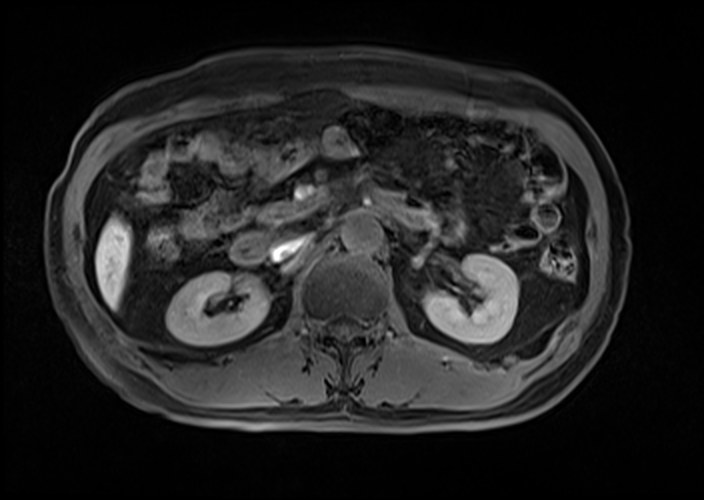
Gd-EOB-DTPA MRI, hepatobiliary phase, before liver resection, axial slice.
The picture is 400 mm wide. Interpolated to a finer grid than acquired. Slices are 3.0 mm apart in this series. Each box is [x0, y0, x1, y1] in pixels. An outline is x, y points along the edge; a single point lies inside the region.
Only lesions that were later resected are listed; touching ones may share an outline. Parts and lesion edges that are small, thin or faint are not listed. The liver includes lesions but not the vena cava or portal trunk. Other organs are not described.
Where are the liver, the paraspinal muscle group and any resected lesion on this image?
Liver: outline 112,212 121,212 133,232 131,259 117,309 108,307 96,281 96,244. The right paraspinal muscle group occupies outline 274,346 299,346 305,352 308,370 314,367 318,352 335,358 339,379 329,384 325,401 288,399 265,405 224,405 186,395 172,383 172,374 178,370 229,366. The left paraspinal muscle group lies at outline 390,344 425,352 448,366 463,364 464,368 482,372 505,370 513,376 515,383 507,395 471,407 391,401 374,405 364,399 364,384 354,381 354,364 358,356 383,352.